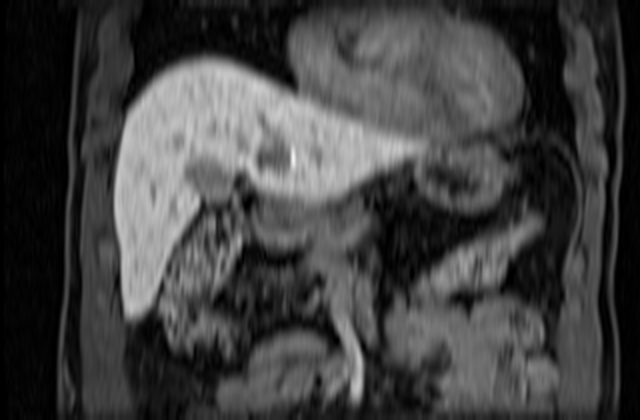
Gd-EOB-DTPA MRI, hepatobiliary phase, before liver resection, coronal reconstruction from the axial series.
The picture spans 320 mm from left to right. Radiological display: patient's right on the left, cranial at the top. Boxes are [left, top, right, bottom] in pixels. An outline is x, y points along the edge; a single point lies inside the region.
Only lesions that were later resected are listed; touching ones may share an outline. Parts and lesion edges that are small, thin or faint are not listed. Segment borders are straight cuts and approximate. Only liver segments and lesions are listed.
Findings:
- Segment 2: outline 313,105 324,105 327,112 340,112 343,119 368,119 371,126 390,126 393,133 424,133 425,152 289,154 288,148 294,147 308,131
- Segment 3: [256, 154, 415, 202]
- Segment 4: outline 205,56 224,56 267,91 311,106 289,159 257,160 269,173 255,181 248,167 201,160 178,124 176,99 190,82 190,64
- Segment 5: [114, 147, 199, 328]
- Segment 8: outline 183,63 189,64 189,82 175,99 175,117 177,124 185,127 193,146 117,146 128,106 142,96 149,84 156,84 165,70 180,70
This slice passes through no resected lesion.